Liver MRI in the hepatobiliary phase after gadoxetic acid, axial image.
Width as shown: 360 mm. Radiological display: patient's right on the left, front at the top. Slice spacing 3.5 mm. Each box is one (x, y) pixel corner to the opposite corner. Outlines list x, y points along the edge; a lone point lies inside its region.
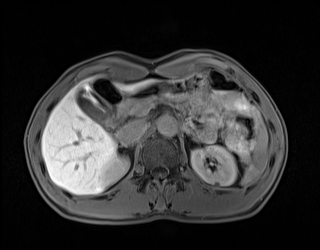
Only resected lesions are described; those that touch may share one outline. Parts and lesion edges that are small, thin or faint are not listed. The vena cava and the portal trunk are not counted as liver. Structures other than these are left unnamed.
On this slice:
- Liver: box (41, 76) to (117, 196) and outline 150,78 157,78 158,80 156,82 154,82 152,84 147,86 145,88 136,92 132,95 123,94 114,87 114,84 117,81 125,84 130,84 131,83 136,83 145,79 149,79
- Spleen: outline 261,128 265,132 265,137 267,142 267,154 265,158 264,166 253,181 246,185 243,185 241,182 245,178 245,173 250,165 254,162 254,148 258,144 260,134 259,131
- Right back muscle group (paraspinal): (77, 183) to (156, 217)
- Left back muscle group (paraspinal): (192, 201)
No resected lesion lies on this slice.